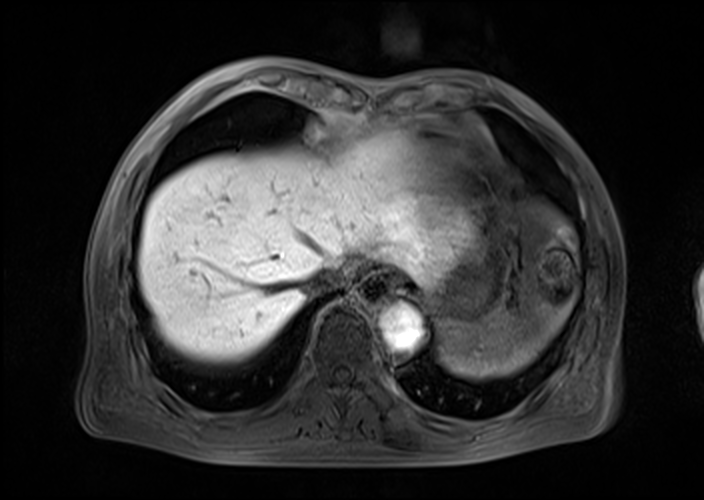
Preoperative liver MRI, hepatobiliary phase (gadoxetate), transverse slice.
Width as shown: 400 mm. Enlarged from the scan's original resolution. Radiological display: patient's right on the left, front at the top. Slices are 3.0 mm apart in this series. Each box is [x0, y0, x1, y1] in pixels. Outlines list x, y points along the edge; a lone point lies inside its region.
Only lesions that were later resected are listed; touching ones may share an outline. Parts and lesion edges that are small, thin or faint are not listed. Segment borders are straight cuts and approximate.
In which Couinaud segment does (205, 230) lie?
S8.
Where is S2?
Outline 370,136 383,136 399,144 414,194 423,194 457,210 469,224 469,243 465,251 431,289 422,289 405,269 391,261 366,257 363,249 334,253 334,160 351,150 354,144 369,140.
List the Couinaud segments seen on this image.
S2, S4, S7 and S8.